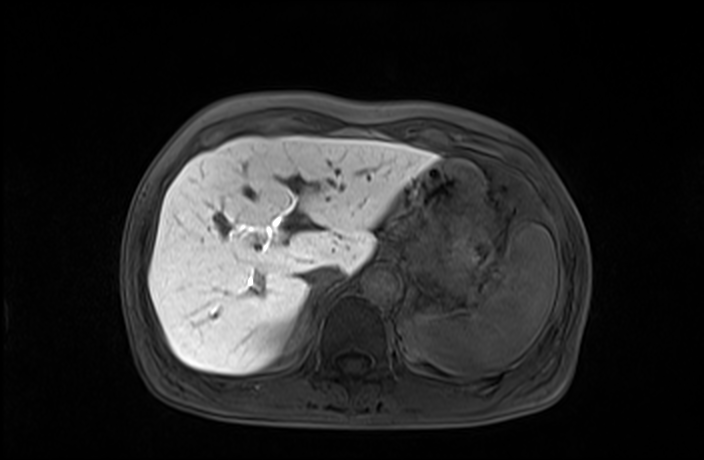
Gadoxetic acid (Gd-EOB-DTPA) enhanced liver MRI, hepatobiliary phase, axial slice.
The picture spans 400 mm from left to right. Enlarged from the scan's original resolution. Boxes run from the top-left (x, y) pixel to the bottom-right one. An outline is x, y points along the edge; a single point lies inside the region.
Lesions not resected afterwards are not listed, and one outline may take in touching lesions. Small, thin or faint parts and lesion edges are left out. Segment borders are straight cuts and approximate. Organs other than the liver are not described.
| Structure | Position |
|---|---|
| segment 1 | (346, 251) |
| segment 3 | (352, 182) |
| segment 4 | (274, 167) |
| segment 7 | (231, 326) |
| segment 8 | (212, 224) |
This slice passes through no resected lesion.